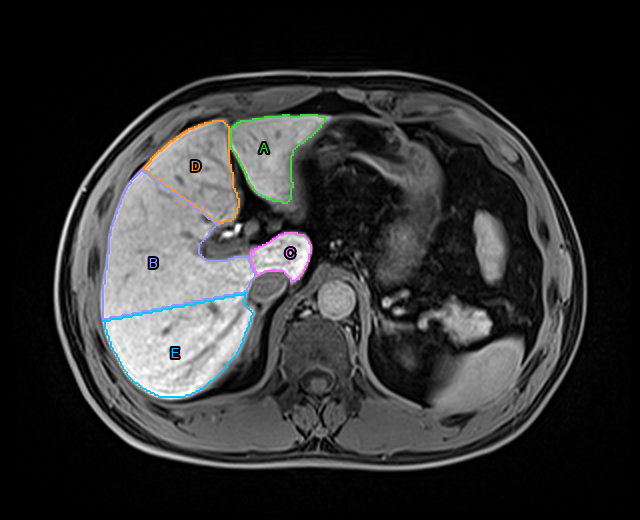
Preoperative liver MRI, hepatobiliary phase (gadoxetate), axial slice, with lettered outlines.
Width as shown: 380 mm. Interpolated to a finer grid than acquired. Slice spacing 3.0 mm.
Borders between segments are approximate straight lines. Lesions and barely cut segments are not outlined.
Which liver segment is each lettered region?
A: segment 3
B: segment 5
C: segment 1
D: segment 4
E: segment 6